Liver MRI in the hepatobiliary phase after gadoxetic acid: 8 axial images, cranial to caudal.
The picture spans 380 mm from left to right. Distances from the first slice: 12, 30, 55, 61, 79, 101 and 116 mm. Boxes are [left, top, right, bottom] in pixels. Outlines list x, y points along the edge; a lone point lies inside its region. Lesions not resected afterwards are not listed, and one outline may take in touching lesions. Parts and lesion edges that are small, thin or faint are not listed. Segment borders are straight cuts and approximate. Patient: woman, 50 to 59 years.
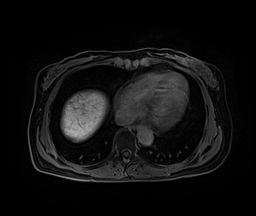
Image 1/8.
Cuts S4, S7 and S8.
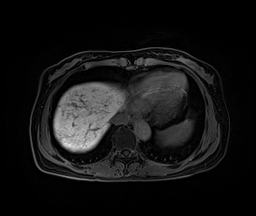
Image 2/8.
Cuts S2, S4, S7 and S8.
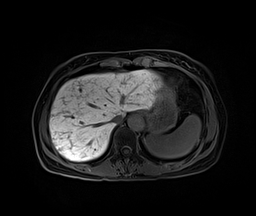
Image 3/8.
Cuts S2, S4, S7 and S8.
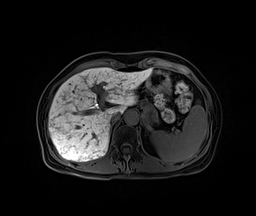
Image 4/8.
Cuts S1, S3, S4, S5 and S6.
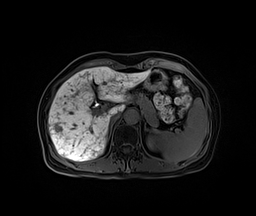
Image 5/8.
Cuts S1, S3, S4, S5 and S6. Hepatic lesion at [54, 123, 62, 132], in S5, 16 mm across on this slice, darker than the surrounding parenchyma.
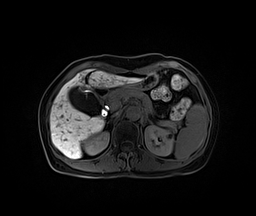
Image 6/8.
Cuts S3, S4, S5 and S6.
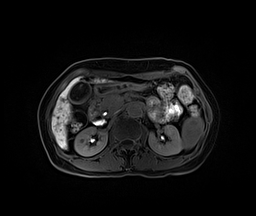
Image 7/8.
Cuts the liver.
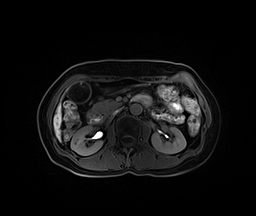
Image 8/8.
Cuts the liver.
Impression: hepatic lesion in S5, up to 16 mm across; later resected. Pathology after resection: acute liver injury. Pathology of the surrounding liver: hepatitis.